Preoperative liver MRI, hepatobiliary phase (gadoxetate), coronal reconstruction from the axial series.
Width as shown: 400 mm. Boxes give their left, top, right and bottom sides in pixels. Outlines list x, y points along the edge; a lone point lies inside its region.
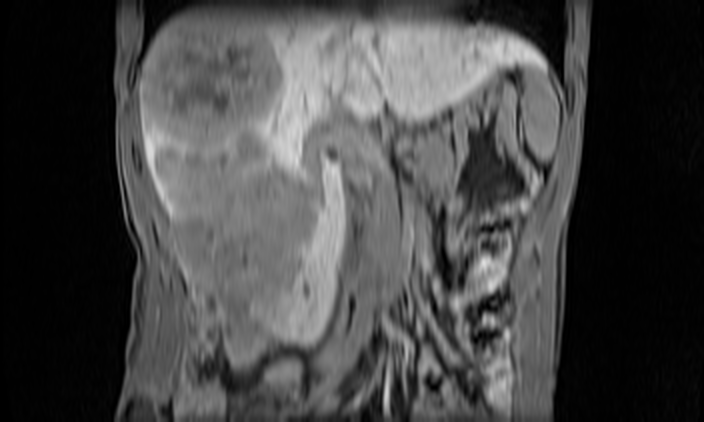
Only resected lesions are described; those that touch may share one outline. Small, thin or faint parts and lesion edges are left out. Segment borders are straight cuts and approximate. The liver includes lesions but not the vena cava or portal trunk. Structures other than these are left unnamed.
The liver is seen at outline (225, 5) (305, 11) (367, 37) (490, 42) (547, 64) (509, 62) (436, 115) (403, 120) (385, 104) (359, 126) (338, 100) (309, 127) (303, 151) (324, 148) (325, 162) (339, 164) (347, 201) (331, 325) (315, 352) (256, 321) (209, 326) (188, 315) (174, 228) (146, 162) (138, 91) (150, 48) (179, 16). Spleen: outline (527, 74) (541, 75) (547, 88) (553, 91) (555, 109) (559, 112) (555, 117) (557, 130) (553, 138) (553, 151) (546, 157) (539, 157) (526, 141) (524, 96) (526, 85) (530, 83). The hepatic lesion lies at outline (202, 11) (245, 11) (269, 43) (283, 88) (253, 133) (267, 149) (261, 162) (321, 191) (295, 288) (256, 321) (188, 315) (196, 280) (182, 272) (172, 225) (182, 196) (152, 167) (164, 143) (148, 125) (150, 69) (174, 27), in Couinaud segments V, VI and VII, longest diameter 179 mm here, hypointense to the surrounding liver.